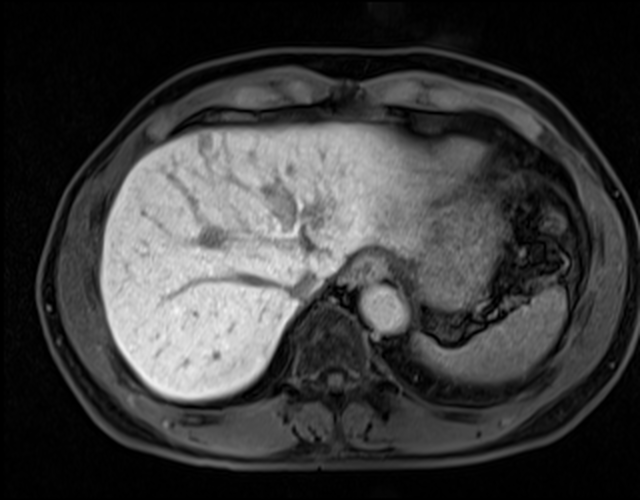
Gadoxetic acid (Gd-EOB-DTPA) enhanced liver MRI, hepatobiliary phase, axial slice.
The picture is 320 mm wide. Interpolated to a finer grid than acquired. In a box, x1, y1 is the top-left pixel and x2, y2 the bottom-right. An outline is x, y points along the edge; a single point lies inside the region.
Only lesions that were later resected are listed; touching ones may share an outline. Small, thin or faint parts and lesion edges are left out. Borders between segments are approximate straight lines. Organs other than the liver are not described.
{"S1": "outline 318,248 335,248 345,258 345,263 333,275 325,279 316,279 311,273 304,271 296,261 296,256 300,252 307,254", "S2": "x1=296 y1=122 x2=425 y2=255", "S4": "outline 208,126 295,126 311,251 300,251 295,261 290,259 150,157 176,136", "S7": "x1=96 y1=274 x2=297 y2=401", "S8": "outline 144,154 260,240 297,262 303,270 301,277 293,285 250,285 239,281 96,273 94,258 106,206 124,174"}
No resected lesion lies on this slice.